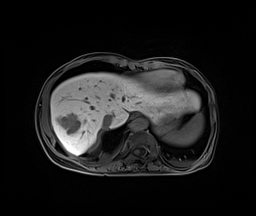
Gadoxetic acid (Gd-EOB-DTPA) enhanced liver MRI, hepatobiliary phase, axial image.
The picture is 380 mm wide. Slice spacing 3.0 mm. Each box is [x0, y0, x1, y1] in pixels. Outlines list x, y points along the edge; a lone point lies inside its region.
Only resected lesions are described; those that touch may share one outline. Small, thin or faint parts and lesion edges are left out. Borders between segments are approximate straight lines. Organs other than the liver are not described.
S1 lies at outline 117,108 121,108 125,110 128,113 128,116 122,124 112,128 110,127 110,125 113,117 110,113. S2 lies at outline 116,75 132,79 138,82 144,88 156,93 169,94 178,91 194,92 199,99 199,106 195,110 185,111 177,116 169,115 158,122 154,122 139,110 127,111 122,107 123,105. S4 is seen at outline 94,73 115,74 122,108 119,107. S7 is seen at outline 58,86 103,116 101,125 96,132 94,142 85,151 79,154 75,154 69,151 63,145 57,136 52,124 51,96. S8 occupies outline 89,73 94,74 118,106 118,107 113,109 104,116 59,86 61,83 68,79. The lesion lies at outline 71,113 76,114 77,120 79,121 80,125 74,132 67,134 67,131 58,123 57,118 59,116 66,116, in S7, 37 mm across on this slice, darker than the surrounding parenchyma.